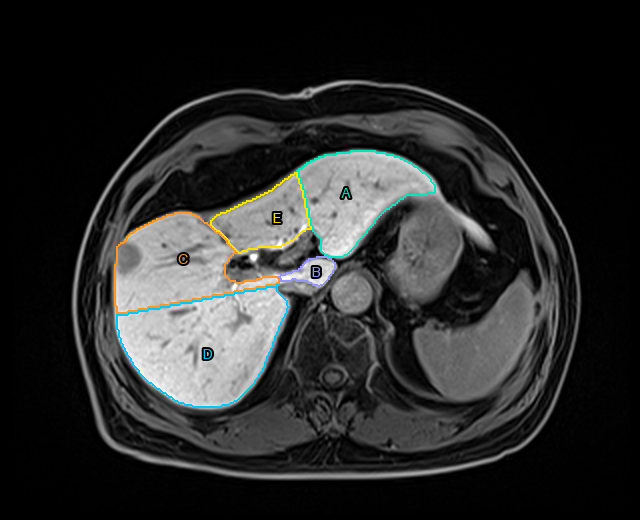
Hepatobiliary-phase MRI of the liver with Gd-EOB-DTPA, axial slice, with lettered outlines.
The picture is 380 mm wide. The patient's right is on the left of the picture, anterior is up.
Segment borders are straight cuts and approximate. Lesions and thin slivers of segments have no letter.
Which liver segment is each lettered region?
A: Couinaud segment II
B: Couinaud segment I
C: Couinaud segment VIII
D: Couinaud segment VII
E: Couinaud segment IV